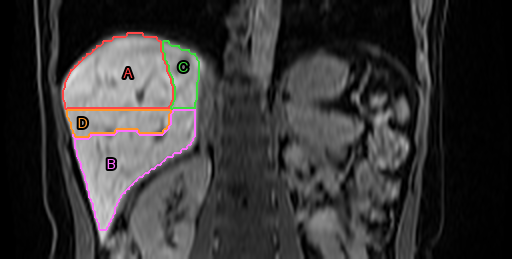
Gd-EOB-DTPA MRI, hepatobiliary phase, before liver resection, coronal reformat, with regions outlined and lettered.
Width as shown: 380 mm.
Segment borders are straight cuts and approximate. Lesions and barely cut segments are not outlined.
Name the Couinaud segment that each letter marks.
A: segment VIII
B: segment VI
C: segment VII
D: segment V